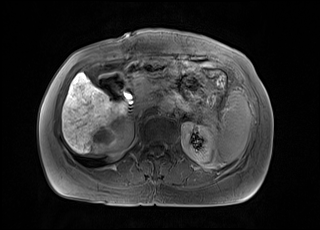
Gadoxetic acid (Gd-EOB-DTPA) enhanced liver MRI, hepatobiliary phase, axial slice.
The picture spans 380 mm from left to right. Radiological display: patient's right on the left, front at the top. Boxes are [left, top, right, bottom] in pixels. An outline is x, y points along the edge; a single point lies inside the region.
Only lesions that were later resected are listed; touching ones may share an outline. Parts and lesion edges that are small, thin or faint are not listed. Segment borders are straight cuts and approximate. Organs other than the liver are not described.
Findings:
- Segment V (right anterior section, inferior): outline 79,73 84,74 93,86 107,95 111,102 117,104 122,103 124,108 121,110 62,114 63,105 70,85
- Segment VI (right posterior section, inferior): [62, 110, 123, 152]
- Liver lesion: [92, 126, 115, 145]; lying in segment VI; measuring 29 mm on this slice; hypointense relative to the liver